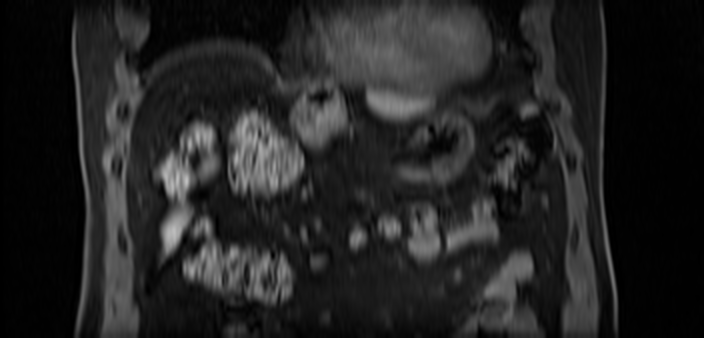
Gd-EOB-DTPA MRI, hepatobiliary phase, before liver resection, coronal reformatted image.
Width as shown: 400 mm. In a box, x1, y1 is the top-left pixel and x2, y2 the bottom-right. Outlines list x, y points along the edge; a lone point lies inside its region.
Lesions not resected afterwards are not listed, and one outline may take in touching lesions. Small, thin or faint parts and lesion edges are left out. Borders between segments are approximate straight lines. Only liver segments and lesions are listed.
Segment II is seen at outline 371,90 414,90 417,95 426,95 433,104 423,105 418,115 379,115 368,104. Segment V occupies outline 177,206 188,206 191,215 181,228 179,241 175,244 173,252 166,252 166,249 162,246 166,241 162,236 164,223 166,217 170,217.
This slice passes through no resected lesion.